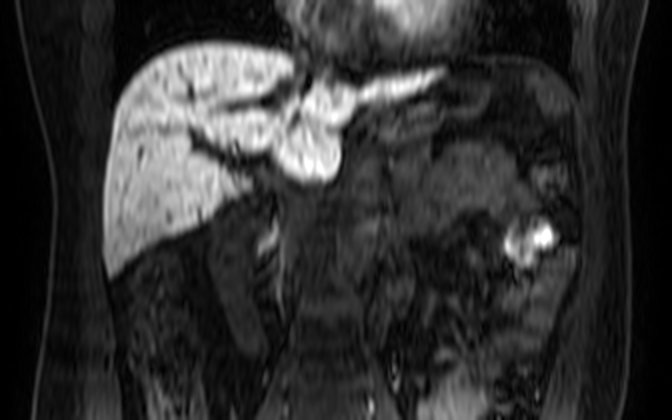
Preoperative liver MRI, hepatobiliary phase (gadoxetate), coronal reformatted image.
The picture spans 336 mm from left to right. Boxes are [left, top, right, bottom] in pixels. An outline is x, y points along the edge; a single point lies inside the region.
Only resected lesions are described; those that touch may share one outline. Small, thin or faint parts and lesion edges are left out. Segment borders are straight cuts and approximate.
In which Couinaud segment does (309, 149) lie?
S1.
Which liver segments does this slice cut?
S1, S2, S4, S5 and S8.